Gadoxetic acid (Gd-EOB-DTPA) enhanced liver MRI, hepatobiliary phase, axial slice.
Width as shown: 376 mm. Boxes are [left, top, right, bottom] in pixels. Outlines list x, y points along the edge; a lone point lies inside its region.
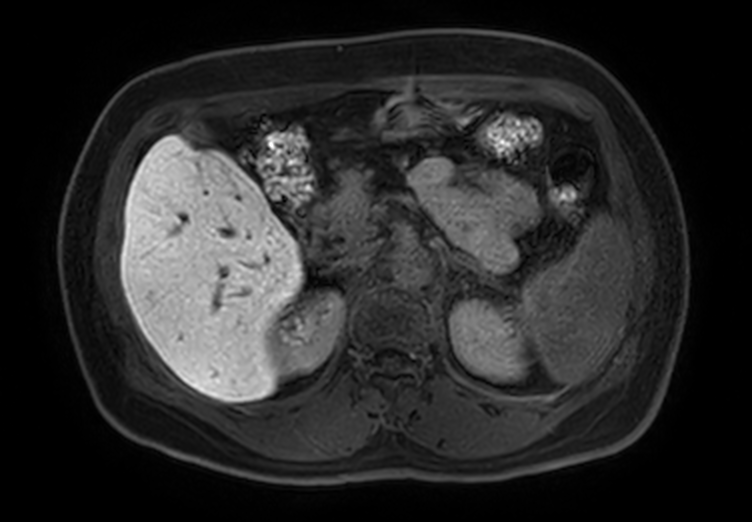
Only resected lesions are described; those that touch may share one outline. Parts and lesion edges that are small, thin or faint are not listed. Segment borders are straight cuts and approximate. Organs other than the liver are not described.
Segment V is seen at outline 186,120 205,124 211,139 259,188 271,213 295,244 301,275 122,273 126,202 134,176 152,146 179,130. Segment VI is seen at outline 122,274 299,276 297,289 275,312 265,336 273,368 271,391 255,399 226,401 186,383 160,357 142,331 126,297. The hepatic lesion occupies outline 186,120 197,120 205,124 209,132 209,141 205,147 201,149 192,149 188,147 188,144 182,139 180,135 180,126 182,122, lying in segment V, 17 mm across on this slice, hypointense to the surrounding liver.